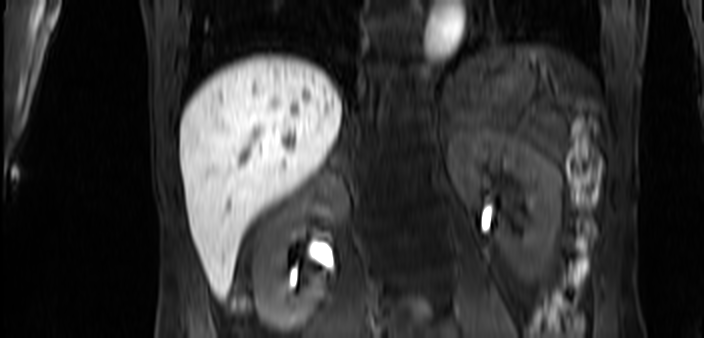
Gadoxetic acid (Gd-EOB-DTPA) enhanced liver MRI, hepatobiliary phase, coronal reformat.
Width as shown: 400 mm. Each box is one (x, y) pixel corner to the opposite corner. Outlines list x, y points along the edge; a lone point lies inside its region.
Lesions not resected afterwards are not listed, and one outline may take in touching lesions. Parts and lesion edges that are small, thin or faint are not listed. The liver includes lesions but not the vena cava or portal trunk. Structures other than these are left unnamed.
{"liver": "(180, 53) to (341, 300)", "spleen": "(552, 58) to (591, 83)"}
No lesion that was later resected is cut by this slice.